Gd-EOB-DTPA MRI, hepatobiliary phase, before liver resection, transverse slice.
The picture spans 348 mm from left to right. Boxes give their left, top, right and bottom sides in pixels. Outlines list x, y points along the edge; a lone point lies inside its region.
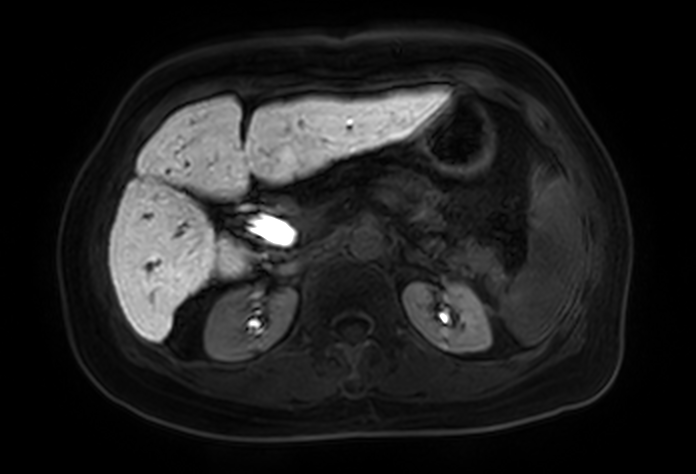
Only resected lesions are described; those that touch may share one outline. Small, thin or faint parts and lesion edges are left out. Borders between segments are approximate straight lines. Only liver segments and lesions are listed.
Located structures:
- Couinaud segment III: outline (432, 86) (451, 88) (449, 103) (401, 139) (338, 155) (323, 167) (283, 183) (260, 181) (248, 169) (242, 142) (254, 114) (266, 106) (308, 96) (367, 100)
- Couinaud segment IV: outline (224, 96) (233, 96) (239, 102) (241, 143) (249, 170) (249, 187) (231, 201) (212, 199) (204, 193) (164, 125) (168, 118) (188, 106)
- Couinaud segment V: outline (162, 124) (207, 196) (193, 197) (205, 208) (213, 237) (217, 240) (222, 234) (231, 234) (243, 242) (251, 250) (245, 263) (235, 259) (110, 261) (114, 218) (126, 186) (140, 177) (136, 173) (136, 158)
- Couinaud segment VI: outline (126, 260) (235, 260) (239, 265) (233, 271) (214, 269) (179, 302) (173, 310) (169, 331) (156, 341) (138, 333) (120, 305) (110, 262)
No resected lesion lies on this slice.